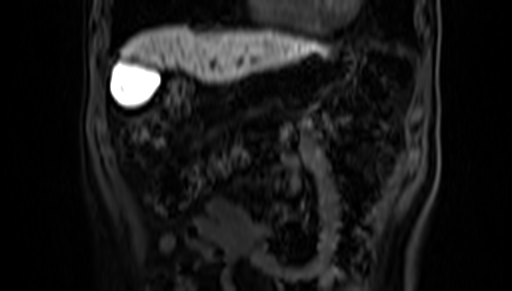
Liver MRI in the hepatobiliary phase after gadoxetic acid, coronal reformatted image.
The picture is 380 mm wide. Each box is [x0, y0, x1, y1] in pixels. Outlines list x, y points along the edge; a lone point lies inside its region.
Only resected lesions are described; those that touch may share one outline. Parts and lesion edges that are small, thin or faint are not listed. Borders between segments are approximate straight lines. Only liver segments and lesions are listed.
{"Couinaud segment II": "outline 237,28 272,28 274,32 288,32 290,36 304,36 306,40 316,40 318,44 324,44 327,51 310,52 308,56 186,55 190,51 190,37 193,32 235,32", "Couinaud segment III": "outline 185,56 297,59 290,60 288,64 274,64 272,68 262,68 260,72 248,72 246,76 240,76 238,80 227,80 224,84 207,84 193,72 186,71 186,65 182,63 182,57", "Couinaud segment IV": "outline 167,24 184,24 191,33 189,51 181,57 181,63 185,68 159,68 157,64 141,64 139,60 124,59 122,49 133,36 137,36 139,32 149,32 151,28 165,28"}